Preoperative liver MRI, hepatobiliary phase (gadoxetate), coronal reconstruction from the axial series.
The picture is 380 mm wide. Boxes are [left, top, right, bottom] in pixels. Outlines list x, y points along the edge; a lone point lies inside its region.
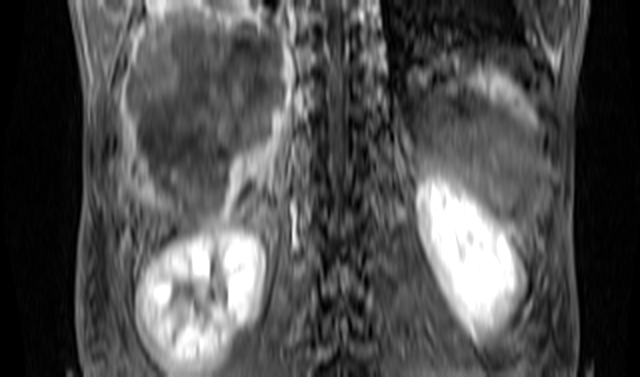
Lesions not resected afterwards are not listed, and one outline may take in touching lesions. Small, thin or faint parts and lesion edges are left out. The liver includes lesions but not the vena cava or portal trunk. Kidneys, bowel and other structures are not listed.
Findings:
- Liver: box [118, 0, 293, 223] and point (497, 88) and point (528, 111)
- Spleen: [402, 106, 547, 235]
- Liver lesion: [124, 0, 291, 223]; 140 mm across on this slice; hypointense to the surrounding liver